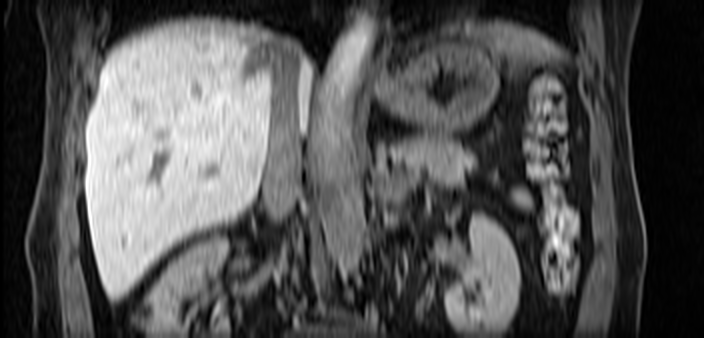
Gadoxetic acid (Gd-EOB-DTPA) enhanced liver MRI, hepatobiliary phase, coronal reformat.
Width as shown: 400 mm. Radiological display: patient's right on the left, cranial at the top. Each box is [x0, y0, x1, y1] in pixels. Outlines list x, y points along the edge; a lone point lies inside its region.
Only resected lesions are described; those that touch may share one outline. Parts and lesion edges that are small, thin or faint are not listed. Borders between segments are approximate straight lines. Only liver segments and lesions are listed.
Segment 1: [298, 58, 311, 126]. Segment 5 is seen at [86, 126, 269, 305]. Segment 8: [88, 16, 271, 126].